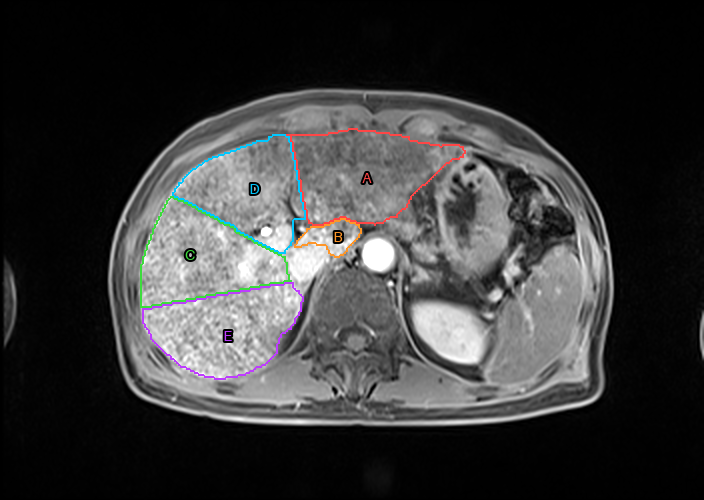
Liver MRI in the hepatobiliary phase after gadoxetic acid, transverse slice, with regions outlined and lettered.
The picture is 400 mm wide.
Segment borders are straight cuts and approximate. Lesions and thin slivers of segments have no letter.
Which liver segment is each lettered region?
A: S3
B: S1
C: S5
D: S4
E: S6